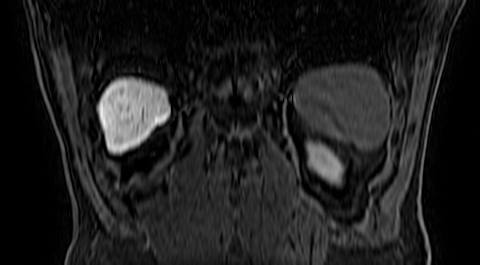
Preoperative liver MRI, hepatobiliary phase (gadoxetate), coronal reformatted image.
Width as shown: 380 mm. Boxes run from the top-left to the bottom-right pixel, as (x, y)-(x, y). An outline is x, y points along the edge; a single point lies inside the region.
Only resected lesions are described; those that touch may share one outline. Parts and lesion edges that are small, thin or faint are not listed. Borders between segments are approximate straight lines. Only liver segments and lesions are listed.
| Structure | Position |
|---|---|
| S6 | (126, 120) |
| S7 | (124, 86) |
No lesion that was later resected is cut by this slice.